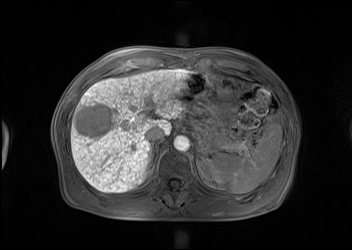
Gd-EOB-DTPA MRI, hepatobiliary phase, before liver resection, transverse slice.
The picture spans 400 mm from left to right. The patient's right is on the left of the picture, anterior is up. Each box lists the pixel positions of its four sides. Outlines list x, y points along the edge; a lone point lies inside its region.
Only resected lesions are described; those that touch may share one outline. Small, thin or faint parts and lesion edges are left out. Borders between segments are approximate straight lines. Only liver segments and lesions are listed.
Segment I: (164, 124). Segment II: (166, 85). Segment IV lies at (134, 92). Segment VII lies at (116, 168). Segment VIII is seen at (99, 121). The focal liver lesion is seen at left=74, top=104, right=114, bottom=138, lying in segment VIII, longest diameter 47 mm here, darker than the surrounding parenchyma.